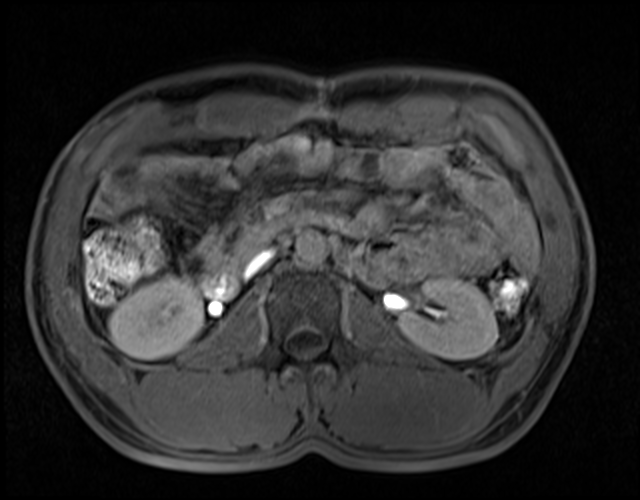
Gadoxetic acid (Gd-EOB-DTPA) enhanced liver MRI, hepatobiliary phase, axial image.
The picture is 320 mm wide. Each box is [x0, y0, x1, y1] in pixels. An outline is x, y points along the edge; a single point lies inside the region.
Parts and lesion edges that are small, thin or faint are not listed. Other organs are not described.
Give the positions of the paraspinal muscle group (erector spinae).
The right paraspinal muscle group (erector spinae) occupies outline 250,370 259,372 268,382 279,382 284,374 297,374 299,378 303,407 295,414 297,419 289,431 277,441 237,449 184,445 160,433 142,417 134,403 138,382 146,376 221,376. Left paraspinal muscle group (erector spinae): outline 360,362 449,372 469,382 481,394 481,415 459,435 437,443 396,445 358,439 336,427 318,407 316,384 324,376 331,376 339,390 348,372.